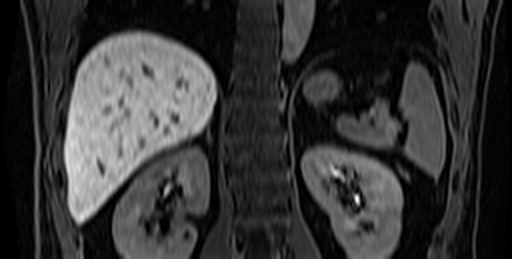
Liver MRI in the hepatobiliary phase after gadoxetic acid, coronal reconstruction from the axial series.
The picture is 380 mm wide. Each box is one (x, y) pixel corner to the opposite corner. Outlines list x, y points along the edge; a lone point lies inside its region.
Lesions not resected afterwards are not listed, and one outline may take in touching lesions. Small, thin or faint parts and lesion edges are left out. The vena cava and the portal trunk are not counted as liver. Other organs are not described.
The liver is seen at (64, 32) to (215, 222). The spleen lies at (340, 121) to (373, 141) and (404, 61) to (445, 177).